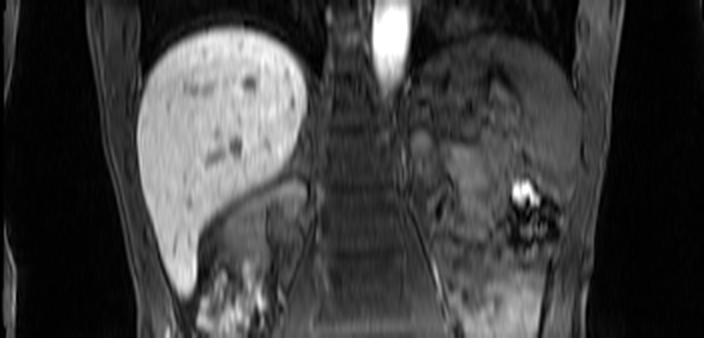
Hepatobiliary-phase MRI of the liver with Gd-EOB-DTPA, coronal reformat.
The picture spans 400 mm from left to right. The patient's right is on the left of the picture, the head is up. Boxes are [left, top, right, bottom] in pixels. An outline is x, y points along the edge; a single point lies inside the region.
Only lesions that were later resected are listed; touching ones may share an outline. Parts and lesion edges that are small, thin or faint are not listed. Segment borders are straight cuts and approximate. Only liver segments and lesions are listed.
Segment VI is seen at outline 138,148 291,148 291,157 268,184 257,184 236,200 229,200 203,228 197,244 197,289 188,300 181,300 172,289 162,262 142,194. Segment VII lies at [136, 26, 307, 147].